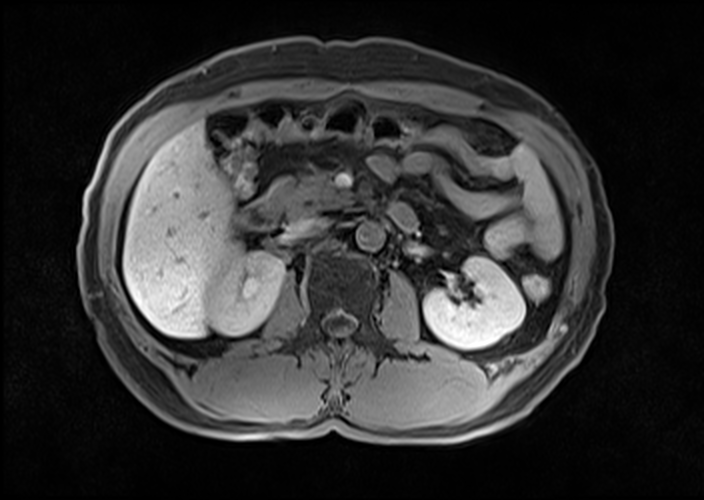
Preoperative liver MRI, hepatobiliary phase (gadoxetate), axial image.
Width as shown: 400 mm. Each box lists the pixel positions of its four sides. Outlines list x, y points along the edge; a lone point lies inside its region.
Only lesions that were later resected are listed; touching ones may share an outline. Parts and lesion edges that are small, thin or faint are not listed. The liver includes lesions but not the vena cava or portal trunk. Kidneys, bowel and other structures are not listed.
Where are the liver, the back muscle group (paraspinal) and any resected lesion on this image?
The liver occupies outline (200, 118) (203, 118) (203, 145) (219, 181) (231, 198) (231, 213) (225, 251) (211, 268) (201, 294) (203, 333) (180, 337) (158, 329) (134, 301) (124, 275) (124, 246) (132, 202) (150, 160) (166, 142). The right back muscle group (paraspinal) is seen at outline (270, 354) (291, 354) (298, 366) (304, 356) (314, 354) (323, 354) (329, 360) (329, 373) (319, 394) (321, 403) (311, 413) (285, 417) (238, 415) (208, 405) (190, 385) (190, 374) (198, 366). The left back muscle group (paraspinal) lies at outline (354, 356) (367, 356) (375, 364) (372, 378) (378, 373) (378, 362) (384, 358) (467, 364) (485, 376) (489, 388) (487, 397) (477, 407) (441, 421) (364, 423) (344, 409) (348, 397) (346, 364).